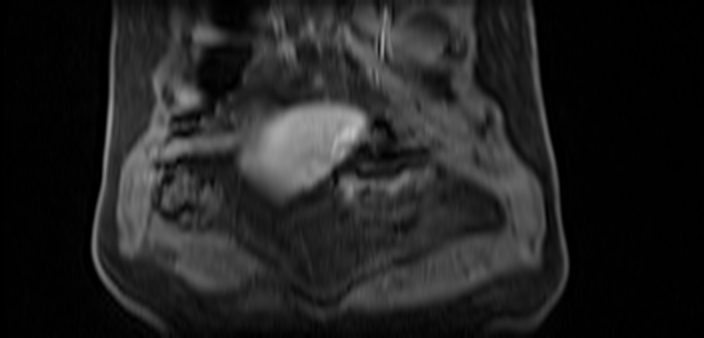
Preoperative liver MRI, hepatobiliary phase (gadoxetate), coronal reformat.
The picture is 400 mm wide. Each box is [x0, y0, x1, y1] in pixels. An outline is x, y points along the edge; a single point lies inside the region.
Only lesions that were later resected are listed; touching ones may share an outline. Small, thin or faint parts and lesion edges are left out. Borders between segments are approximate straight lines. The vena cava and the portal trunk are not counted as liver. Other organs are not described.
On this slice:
- Liver: outline 309,106 342,106 353,116 366,116 363,135 324,179 318,179 308,189 297,189 286,200 271,200 262,191 270,190 272,186 249,179 238,154 254,146 261,127 268,127 279,116 296,116
This slice passes through no resected lesion.